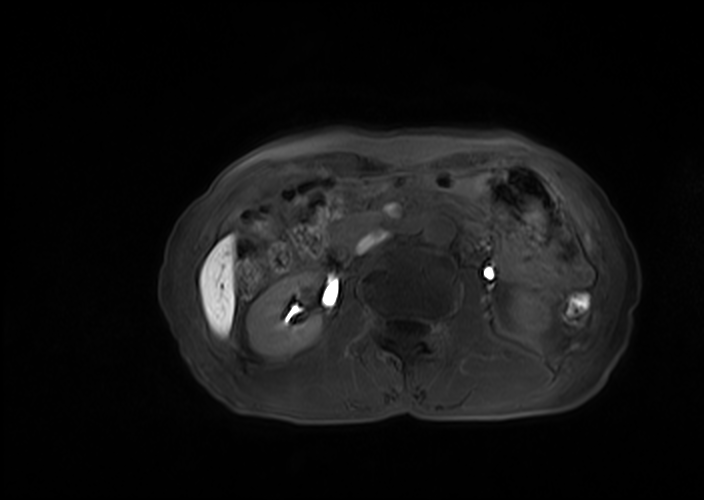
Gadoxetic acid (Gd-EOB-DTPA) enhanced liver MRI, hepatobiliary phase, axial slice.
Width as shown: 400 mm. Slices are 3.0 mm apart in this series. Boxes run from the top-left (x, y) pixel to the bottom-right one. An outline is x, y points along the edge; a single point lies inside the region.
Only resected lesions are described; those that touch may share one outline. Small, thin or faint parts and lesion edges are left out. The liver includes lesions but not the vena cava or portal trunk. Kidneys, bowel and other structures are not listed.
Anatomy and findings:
- Liver: (202, 234) to (233, 335)
- Right back muscle group (paraspinal): (334, 381)
- Left back muscle group (paraspinal): (485, 384)